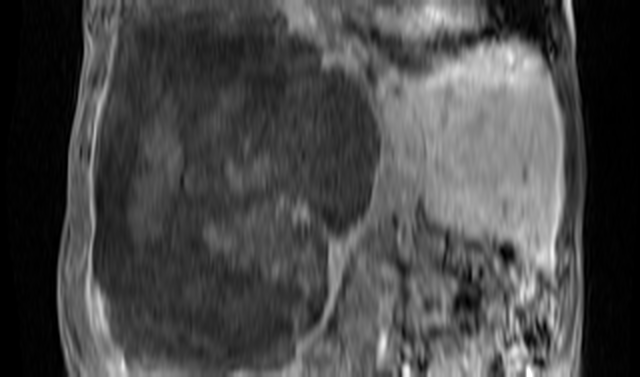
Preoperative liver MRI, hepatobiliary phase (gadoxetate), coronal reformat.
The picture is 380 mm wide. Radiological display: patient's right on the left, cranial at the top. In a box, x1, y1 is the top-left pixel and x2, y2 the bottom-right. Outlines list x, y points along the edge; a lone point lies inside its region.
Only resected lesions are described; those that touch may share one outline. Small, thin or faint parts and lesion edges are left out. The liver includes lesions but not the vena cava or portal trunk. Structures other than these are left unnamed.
Liver: x1=84 y1=0 x2=567 y2=376. The lesion occupies x1=90 y1=0 x2=401 y2=376, longest diameter 248 mm here, hypointense to the surrounding liver.